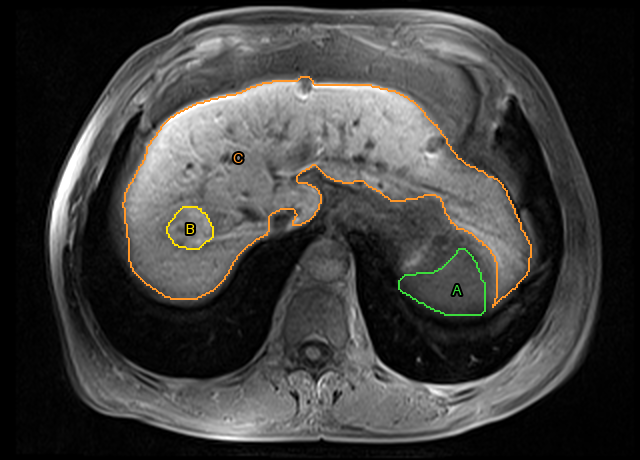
Liver MRI in the hepatobiliary phase after gadoxetic acid, axial image, with lettered outlines.
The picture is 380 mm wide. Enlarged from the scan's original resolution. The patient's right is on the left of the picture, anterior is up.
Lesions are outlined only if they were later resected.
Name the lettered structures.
A: spleen
B: lesion (later resected)
C: liver